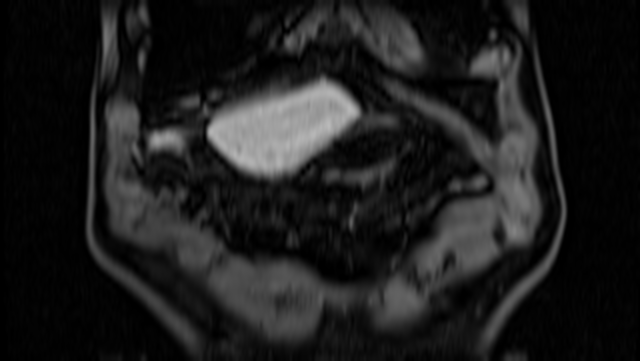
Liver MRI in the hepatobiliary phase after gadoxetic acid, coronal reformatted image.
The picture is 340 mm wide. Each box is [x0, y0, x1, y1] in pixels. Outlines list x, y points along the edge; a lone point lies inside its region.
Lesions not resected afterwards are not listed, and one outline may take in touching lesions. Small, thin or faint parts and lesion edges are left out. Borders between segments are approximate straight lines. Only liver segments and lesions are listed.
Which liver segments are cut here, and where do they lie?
Segment II (left lateral section, superior): outline 305,85 336,85 355,102 361,117 334,140 210,140 211,135 242,130 245,124 252,124 259,113 268,113 271,107 276,107 281,96 296,96. Segment III (left lateral section, inferior) lies at [210, 141, 333, 185]. Segment IV (left medial section): outline 256,102 277,102 277,105 271,106 268,112 259,112 253,122 245,123 242,129 229,129 226,134 209,135 208,125 217,113 224,113 227,107 254,107.